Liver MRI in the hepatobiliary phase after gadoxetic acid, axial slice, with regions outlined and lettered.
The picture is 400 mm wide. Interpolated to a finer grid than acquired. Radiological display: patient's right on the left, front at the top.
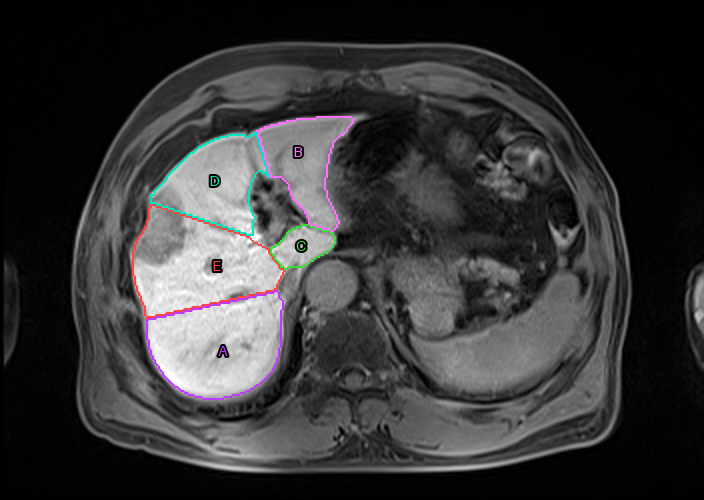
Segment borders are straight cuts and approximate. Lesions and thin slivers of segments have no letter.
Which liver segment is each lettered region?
A: segment VII (right posterior section, superior)
B: segment III (left lateral section, inferior)
C: segment I (caudate lobe)
D: segment IV (left medial section)
E: segment VIII (right anterior section, superior)